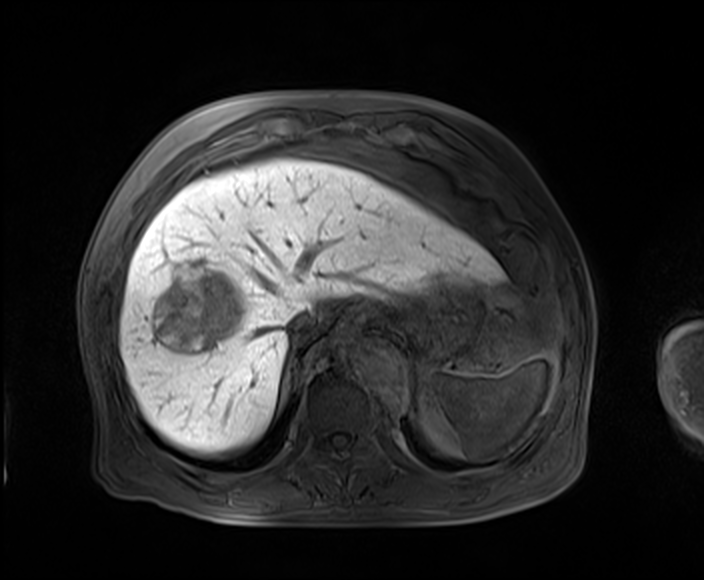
Hepatobiliary-phase MRI of the liver with Gd-EOB-DTPA, transverse slice.
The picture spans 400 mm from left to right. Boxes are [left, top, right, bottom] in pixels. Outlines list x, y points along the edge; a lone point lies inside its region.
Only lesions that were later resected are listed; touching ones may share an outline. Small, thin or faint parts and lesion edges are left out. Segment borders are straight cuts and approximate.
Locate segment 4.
Outline 280,158 285,158 287,166 307,280 307,305 303,307 298,307 256,275 172,203 196,180.
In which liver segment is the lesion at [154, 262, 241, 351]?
Segment 8.
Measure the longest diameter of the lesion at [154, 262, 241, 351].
About 53 mm.
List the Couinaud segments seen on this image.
Segments 2, 4, 7 and 8.
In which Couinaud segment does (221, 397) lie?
Segment 7.
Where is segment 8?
Outline 170,202 256,276 297,306 285,327 133,363 122,361 120,310 128,266 144,232.